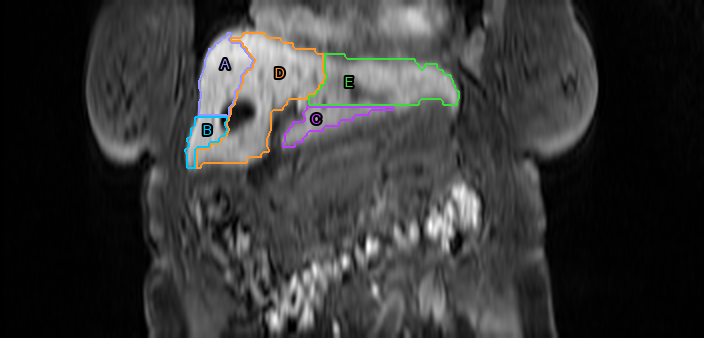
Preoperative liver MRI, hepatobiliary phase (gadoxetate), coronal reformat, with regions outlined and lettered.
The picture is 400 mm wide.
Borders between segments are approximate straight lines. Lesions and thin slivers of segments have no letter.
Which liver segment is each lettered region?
A: segment VIII
B: segment V
C: segment III
D: segment IV
E: segment II